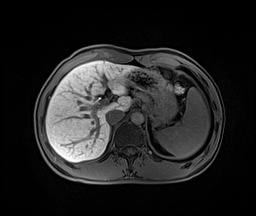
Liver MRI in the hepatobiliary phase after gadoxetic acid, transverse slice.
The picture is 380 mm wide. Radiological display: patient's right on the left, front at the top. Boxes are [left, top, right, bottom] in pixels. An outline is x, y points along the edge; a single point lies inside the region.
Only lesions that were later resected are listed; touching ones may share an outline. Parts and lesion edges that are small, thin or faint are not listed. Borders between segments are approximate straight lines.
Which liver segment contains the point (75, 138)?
Segment VII.
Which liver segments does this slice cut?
Segments I, III, IV, VII and VIII.